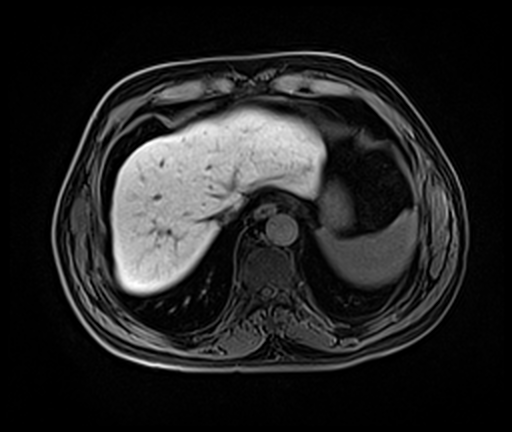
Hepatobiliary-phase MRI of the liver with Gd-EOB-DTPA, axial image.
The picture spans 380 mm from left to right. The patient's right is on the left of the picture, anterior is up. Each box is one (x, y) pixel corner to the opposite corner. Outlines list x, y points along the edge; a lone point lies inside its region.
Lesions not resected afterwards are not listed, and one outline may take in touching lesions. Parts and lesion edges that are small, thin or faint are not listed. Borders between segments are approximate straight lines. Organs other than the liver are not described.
{"segment II": "(254, 147)", "segment IV": "(182, 157)", "segment VII": "(147, 266)", "segment VIII": "(142, 208)"}